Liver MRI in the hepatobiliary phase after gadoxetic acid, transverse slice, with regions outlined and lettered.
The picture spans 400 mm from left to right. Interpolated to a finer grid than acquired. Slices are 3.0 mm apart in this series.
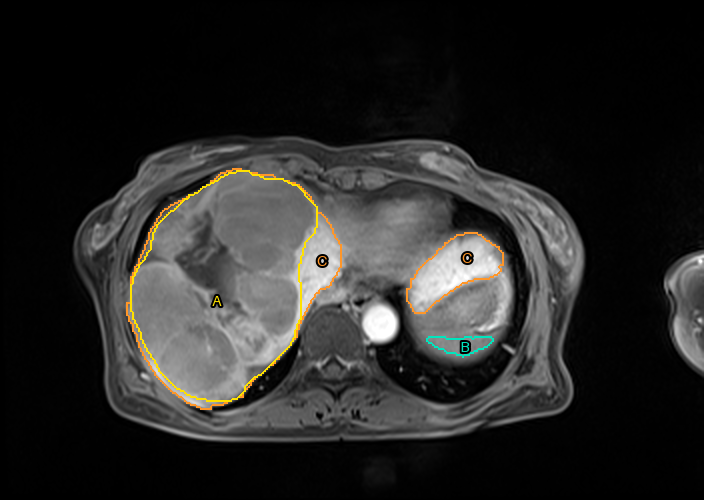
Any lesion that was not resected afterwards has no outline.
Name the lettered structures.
A: lesion (later resected)
B: spleen
C: liver